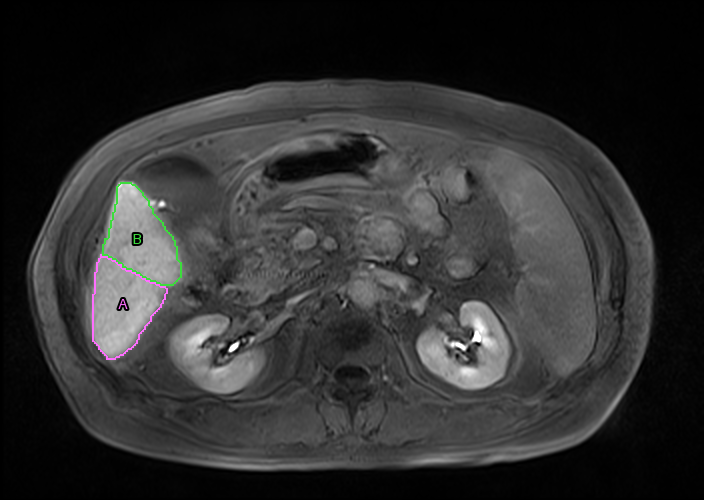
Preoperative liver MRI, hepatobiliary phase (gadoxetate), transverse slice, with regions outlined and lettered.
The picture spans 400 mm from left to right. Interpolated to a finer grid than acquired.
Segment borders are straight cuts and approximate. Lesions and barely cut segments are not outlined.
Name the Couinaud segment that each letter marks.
A: S6
B: S5